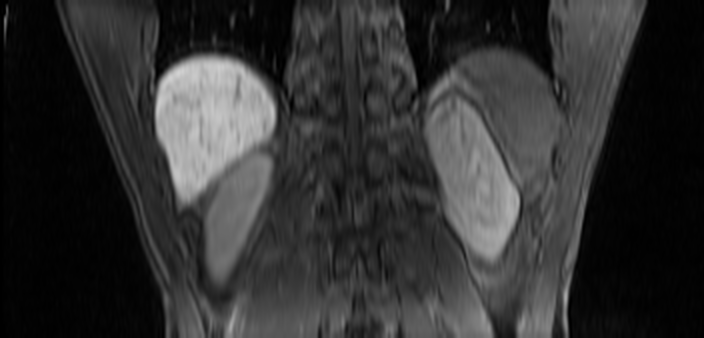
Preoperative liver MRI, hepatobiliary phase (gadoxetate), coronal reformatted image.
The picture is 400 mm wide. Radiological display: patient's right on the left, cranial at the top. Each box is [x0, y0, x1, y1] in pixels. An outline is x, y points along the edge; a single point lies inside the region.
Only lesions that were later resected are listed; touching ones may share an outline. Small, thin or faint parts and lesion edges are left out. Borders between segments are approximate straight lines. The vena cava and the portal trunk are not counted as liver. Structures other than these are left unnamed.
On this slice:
- Liver: outline 197,53 218,53 221,58 236,58 255,74 262,74 269,85 277,114 274,136 265,136 252,152 245,152 243,157 229,163 196,200 183,205 156,135 154,112 160,80 175,63 180,63 183,58 194,58
- Spleen: outline 477,53 514,53 545,80 541,88 551,101 553,120 549,146 539,159 543,178 535,194 524,194 514,178 510,138 498,96 474,78 463,78 464,70 456,67 463,58 474,58
This slice passes through no resected lesion.